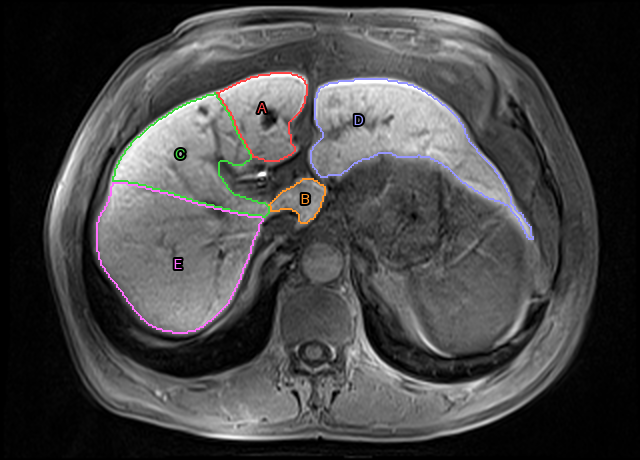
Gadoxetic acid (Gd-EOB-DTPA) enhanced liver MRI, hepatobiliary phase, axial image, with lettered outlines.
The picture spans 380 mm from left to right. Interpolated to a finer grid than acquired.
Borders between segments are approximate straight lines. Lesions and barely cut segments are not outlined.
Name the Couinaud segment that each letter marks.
A: segment IV
B: segment I
C: segment VIII
D: segment III
E: segment VII